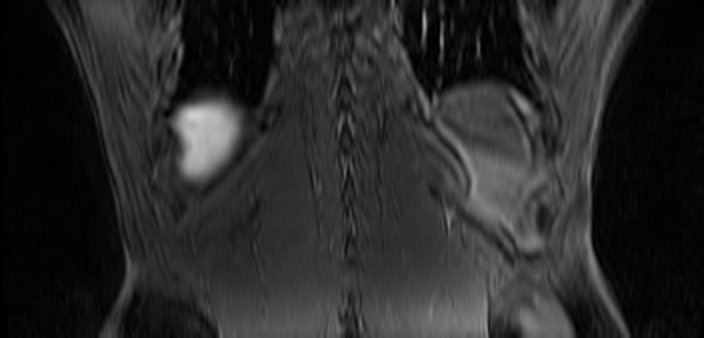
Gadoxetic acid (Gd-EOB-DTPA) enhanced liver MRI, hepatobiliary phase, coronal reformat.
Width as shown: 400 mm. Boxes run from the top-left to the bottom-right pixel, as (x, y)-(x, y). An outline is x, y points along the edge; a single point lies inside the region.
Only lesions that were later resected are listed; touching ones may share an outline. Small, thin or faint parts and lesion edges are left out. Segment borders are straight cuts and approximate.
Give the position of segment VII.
Outline (197, 100) (222, 100) (225, 106) (232, 106) (237, 125) (231, 131) (181, 131) (176, 125) (180, 112) (187, 106) (194, 106).
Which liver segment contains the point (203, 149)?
Segment VI.
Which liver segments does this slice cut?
Segments VI and VII.
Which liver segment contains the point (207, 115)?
Segment VII.